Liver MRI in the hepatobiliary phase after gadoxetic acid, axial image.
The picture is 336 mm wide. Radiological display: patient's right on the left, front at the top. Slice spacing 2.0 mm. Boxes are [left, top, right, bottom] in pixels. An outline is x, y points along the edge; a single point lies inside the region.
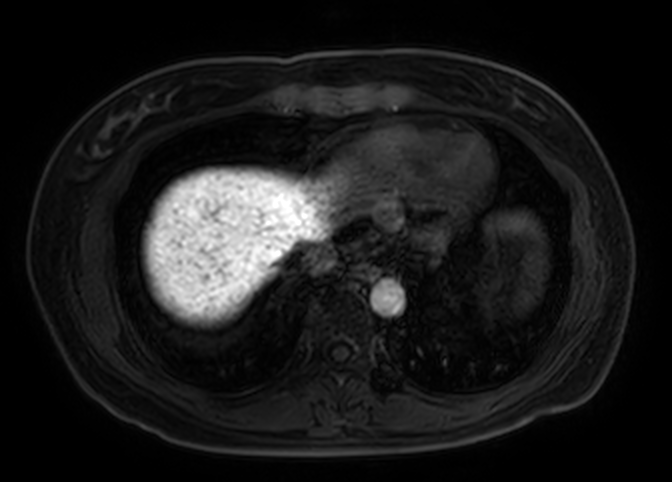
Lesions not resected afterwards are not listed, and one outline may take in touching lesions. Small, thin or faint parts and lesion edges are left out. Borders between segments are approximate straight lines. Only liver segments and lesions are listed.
Segment 2 is seen at outline 296,186 317,190 323,196 323,205 325,206 323,210 323,223 325,227 323,231 315,237 306,237 306,226 304,225 304,218 302,217 302,208 300,207 300,198 298,197 298,188. Segment 4 is seen at outline 208,170 253,170 291,182 297,188 305,237 284,249 166,195 180,180. Segment 7 lies at outline 266,266 269,267 265,277 255,289 251,290 241,305 231,315 215,321 186,319 168,307 162,299 164,296 205,286 232,276 239,276. Segment 8 occupies outline 164,196 269,240 283,248 283,253 271,265 160,297 148,269 146,238.